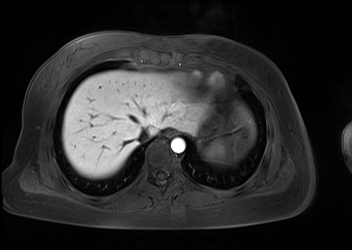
Gadoxetic acid (Gd-EOB-DTPA) enhanced liver MRI, hepatobiliary phase: 6 axial images, cranial to caudal.
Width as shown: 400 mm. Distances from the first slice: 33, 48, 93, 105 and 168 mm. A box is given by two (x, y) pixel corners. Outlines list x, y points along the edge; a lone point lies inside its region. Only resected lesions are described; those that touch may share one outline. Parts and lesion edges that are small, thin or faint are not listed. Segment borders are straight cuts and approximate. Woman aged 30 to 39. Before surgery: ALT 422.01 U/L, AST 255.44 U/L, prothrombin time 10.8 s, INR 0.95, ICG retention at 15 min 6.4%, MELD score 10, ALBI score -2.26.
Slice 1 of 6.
Cuts S2, S4, S7 and S8.
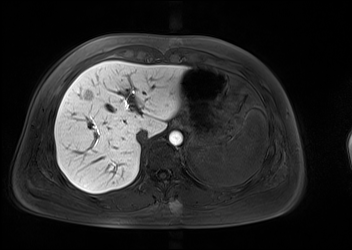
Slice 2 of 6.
Cuts S1, S2, S4, S7 and S8. Lesion at (83, 89)-(93, 101), lying in S8, longest diameter 15 mm here, darker than the surrounding parenchyma.
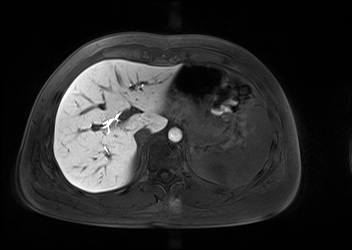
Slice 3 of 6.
Cuts S1, S3, S4, S7 and S8.
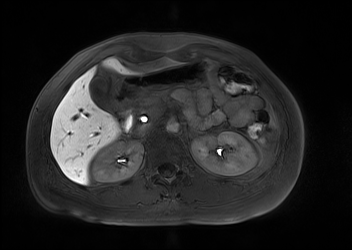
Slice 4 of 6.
Cuts S3, S5 and S6.
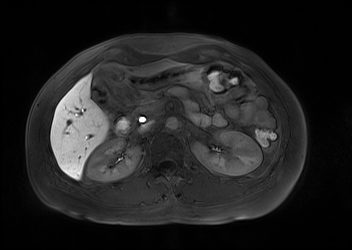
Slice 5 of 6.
Cuts S5 and S6.
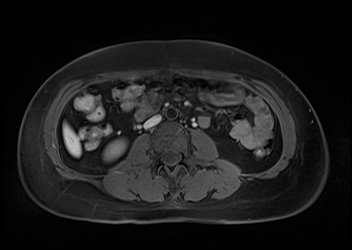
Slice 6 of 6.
Cuts the liver.
Overall: lesion in S8, up to 15 mm across; later resected. Pathology result on record: regenerative nodules.
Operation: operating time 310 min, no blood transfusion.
No post-hepatectomy liver failure of grade B or C was recorded.